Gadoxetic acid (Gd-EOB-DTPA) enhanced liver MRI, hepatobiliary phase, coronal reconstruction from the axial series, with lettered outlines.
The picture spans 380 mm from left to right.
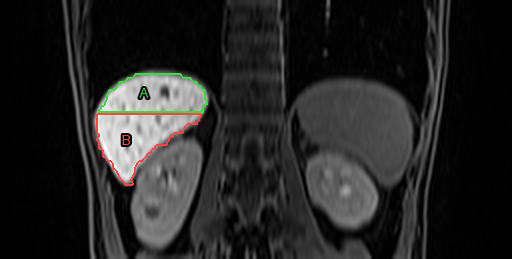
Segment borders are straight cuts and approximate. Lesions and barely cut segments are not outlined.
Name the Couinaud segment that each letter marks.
A: S7
B: S6